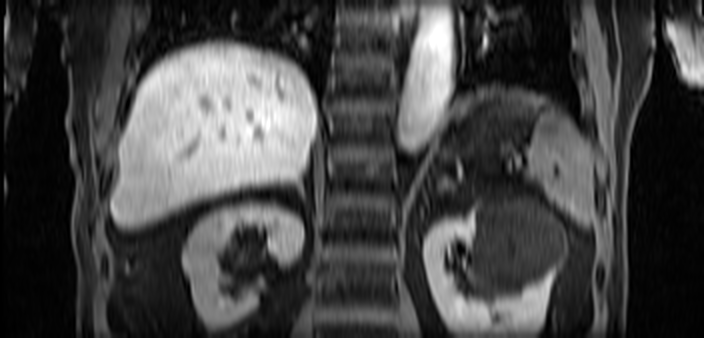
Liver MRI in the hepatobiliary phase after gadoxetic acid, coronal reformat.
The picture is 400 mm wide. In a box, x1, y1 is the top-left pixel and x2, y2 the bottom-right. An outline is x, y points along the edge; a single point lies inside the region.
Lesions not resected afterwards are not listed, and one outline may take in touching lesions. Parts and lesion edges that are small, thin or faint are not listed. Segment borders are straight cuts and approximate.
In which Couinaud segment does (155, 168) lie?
Segment V (right anterior section, inferior).
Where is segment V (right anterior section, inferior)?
Outline 124,132 221,132 221,141 227,146 219,157 209,157 199,165 199,172 191,175 195,180 187,191 191,199 183,202 182,210 171,210 162,221 113,221 110,202 120,178 116,149.
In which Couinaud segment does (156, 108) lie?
Segment VIII (right anterior section, superior).
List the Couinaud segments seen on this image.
Segments V, VI, VII and VIII.
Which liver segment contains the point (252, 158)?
Segment VI (right posterior section, inferior).